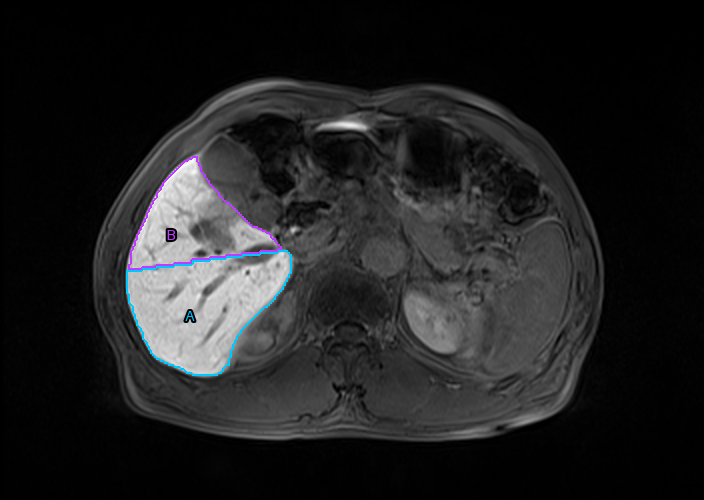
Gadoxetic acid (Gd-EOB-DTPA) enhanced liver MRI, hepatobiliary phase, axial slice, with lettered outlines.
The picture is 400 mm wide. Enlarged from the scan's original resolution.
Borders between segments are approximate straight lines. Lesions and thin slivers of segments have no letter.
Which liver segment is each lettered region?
A: segment VI
B: segment V